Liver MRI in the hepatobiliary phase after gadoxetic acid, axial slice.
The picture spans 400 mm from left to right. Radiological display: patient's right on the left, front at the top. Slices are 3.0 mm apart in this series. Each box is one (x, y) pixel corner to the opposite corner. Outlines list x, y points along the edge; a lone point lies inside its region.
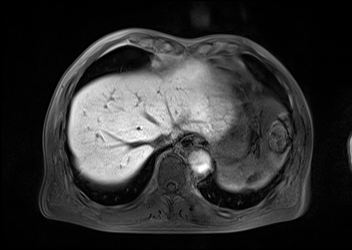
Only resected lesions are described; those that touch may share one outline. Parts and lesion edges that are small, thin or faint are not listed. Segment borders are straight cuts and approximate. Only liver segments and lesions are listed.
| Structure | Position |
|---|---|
| segment 2 | outline 185,63 200,63 203,65 207,69 214,86 232,105 234,120 231,126 227,128 224,133 221,134 220,137 216,140 208,140 200,131 187,130 179,125 169,126 169,75 |
| segment 4 | outline 122,73 144,73 156,76 168,76 168,128 165,129 160,125 105,76 110,74 |
| segment 7 | outline 71,147 152,147 152,151 145,161 127,179 111,184 86,176 77,166 76,156 72,152 |
| segment 8 | outline 102,76 110,81 164,129 164,133 155,139 149,141 151,146 70,146 67,129 73,98 85,85 |
This slice passes through no resected lesion.